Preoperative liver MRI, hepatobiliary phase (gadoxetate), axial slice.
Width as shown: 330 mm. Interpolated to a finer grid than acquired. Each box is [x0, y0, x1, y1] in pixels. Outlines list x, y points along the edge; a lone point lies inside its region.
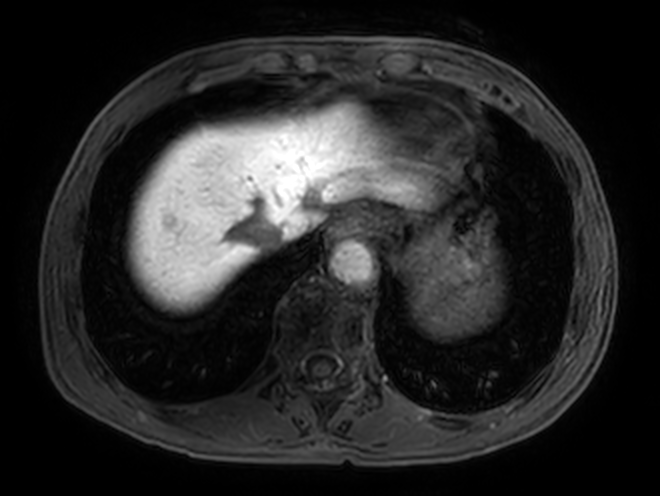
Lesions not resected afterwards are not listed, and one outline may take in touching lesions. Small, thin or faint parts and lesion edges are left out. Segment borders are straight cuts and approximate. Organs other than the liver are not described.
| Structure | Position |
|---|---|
| segment 1 | [270, 206, 321, 239] |
| segment 2 | [248, 104, 433, 213] |
| segment 4 | outline 246,124 263,200 263,205 252,203 251,211 172,151 182,138 200,128 |
| segment 7 | outline 224,238 247,246 251,255 209,297 193,307 162,305 148,293 136,273 134,256 |
| segment 8 | outline 170,150 249,213 232,225 223,239 132,255 140,196 152,172 |
| focal liver lesion | [162, 214, 175, 227]; located in segment 8; 7 mm across on this slice |